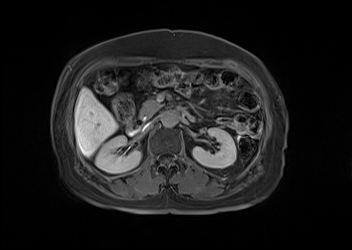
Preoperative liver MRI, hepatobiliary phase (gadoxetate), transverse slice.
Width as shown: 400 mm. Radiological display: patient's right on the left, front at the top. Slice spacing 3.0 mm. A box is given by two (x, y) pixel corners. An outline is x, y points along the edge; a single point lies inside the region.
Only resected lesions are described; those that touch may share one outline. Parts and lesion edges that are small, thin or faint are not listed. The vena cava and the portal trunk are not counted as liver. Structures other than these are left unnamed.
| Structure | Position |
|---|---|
| liver | (75, 87)-(118, 158) |
| right paraspinal muscle group (erector spinae) | (113, 170)-(165, 197) |
| left paraspinal muscle group (erector spinae) | (172, 167)-(224, 196) |
No resected lesion lies on this slice.